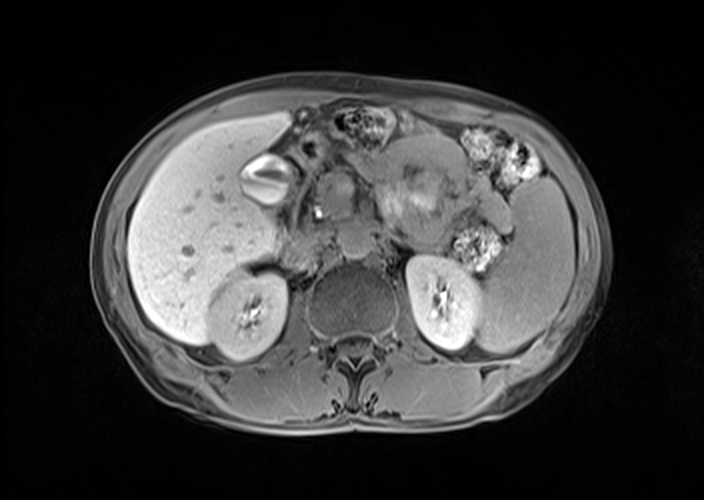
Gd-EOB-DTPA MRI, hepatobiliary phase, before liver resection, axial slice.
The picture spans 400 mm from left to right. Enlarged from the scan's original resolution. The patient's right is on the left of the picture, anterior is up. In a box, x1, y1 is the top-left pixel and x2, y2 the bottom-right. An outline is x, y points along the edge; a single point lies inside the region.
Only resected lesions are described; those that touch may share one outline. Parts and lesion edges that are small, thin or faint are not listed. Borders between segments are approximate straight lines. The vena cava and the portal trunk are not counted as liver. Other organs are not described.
Liver: x1=128 y1=112 x2=291 y2=345. The spleen is seen at x1=482 y1=180 x2=569 y2=351. The right back muscle group (paraspinal) lies at x1=222 y1=358 x2=347 y2=415. The left back muscle group (paraspinal) is seen at x1=360 y1=356 x2=483 y2=413.
No lesion that was later resected is cut by this slice.